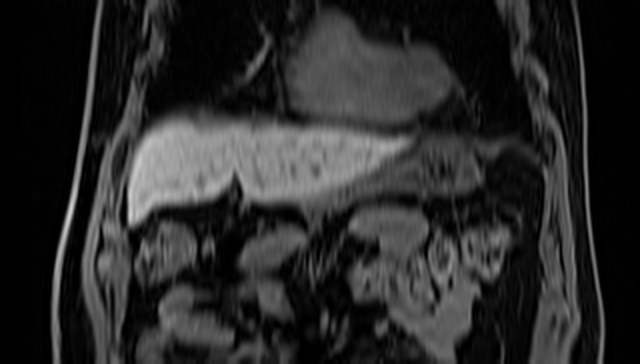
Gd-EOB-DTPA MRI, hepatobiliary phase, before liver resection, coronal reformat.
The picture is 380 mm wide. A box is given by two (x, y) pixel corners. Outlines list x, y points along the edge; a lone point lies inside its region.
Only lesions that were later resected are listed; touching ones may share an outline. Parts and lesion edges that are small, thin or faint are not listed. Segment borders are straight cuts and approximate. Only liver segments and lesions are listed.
Segment II is seen at outline (283, 126) (356, 126) (358, 131) (378, 131) (381, 137) (409, 137) (409, 145) (388, 161) (381, 161) (364, 176) (357, 176) (354, 181) (241, 181) (240, 177) (246, 177) (257, 162) (272, 155). Segment III occupies outline (242, 182) (351, 182) (351, 185) (339, 186) (328, 196) (303, 196) (300, 201) (251, 201) (244, 195). Segment IV lies at outline (165, 121) (192, 121) (194, 126) (244, 121) (246, 126) (280, 126) (281, 135) (270, 156) (257, 161) (246, 176) (235, 176) (210, 201) (151, 206) (139, 221) (130, 221) (128, 188) (136, 153) (148, 132).
No resected lesion lies on this slice.